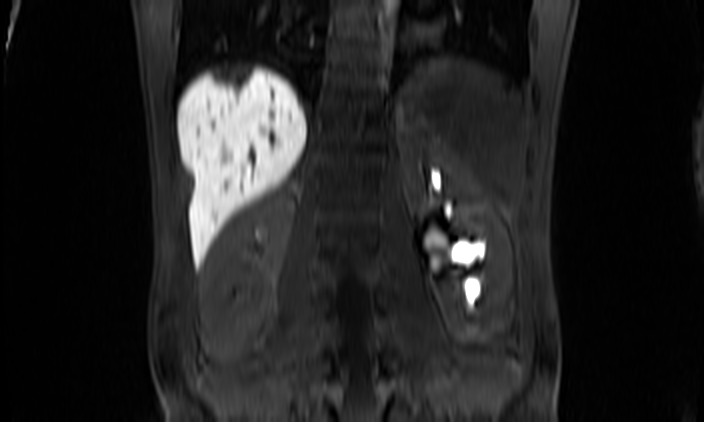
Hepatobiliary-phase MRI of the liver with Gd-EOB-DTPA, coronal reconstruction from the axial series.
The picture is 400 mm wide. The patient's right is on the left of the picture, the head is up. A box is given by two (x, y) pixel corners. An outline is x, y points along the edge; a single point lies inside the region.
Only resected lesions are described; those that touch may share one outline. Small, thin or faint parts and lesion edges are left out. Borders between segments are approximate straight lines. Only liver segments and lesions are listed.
Couinaud segment VI: (216, 196). Couinaud segment VII is seen at (240, 119). The focal liver lesion lies at (210, 58)-(255, 89), lying in Couinaud segment VII, 26 mm across on this slice, darker than the surrounding parenchyma.